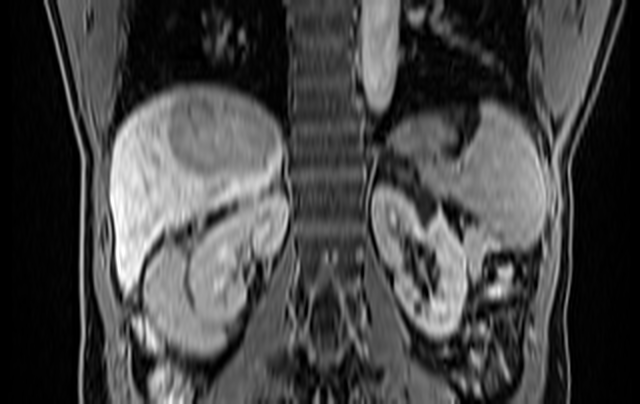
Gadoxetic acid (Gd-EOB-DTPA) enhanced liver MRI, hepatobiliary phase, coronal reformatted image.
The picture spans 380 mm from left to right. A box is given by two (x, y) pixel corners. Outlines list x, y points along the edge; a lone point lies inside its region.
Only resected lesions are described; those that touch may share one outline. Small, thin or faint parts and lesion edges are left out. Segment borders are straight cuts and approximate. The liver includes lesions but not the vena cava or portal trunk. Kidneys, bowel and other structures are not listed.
The liver is seen at outline (175, 86) (216, 86) (219, 91) (234, 91) (247, 101) (256, 101) (279, 127) (281, 170) (260, 196) (229, 201) (210, 211) (193, 211) (184, 221) (165, 226) (163, 236) (145, 253) (135, 286) (123, 292) (116, 266) (114, 213) (110, 210) (114, 137) (121, 121) (153, 96) (162, 96). The spleen occupies outline (483, 101) (508, 106) (529, 132) (539, 167) (539, 210) (543, 213) (531, 246) (508, 241) (484, 211) (463, 201) (454, 190) (464, 175) (464, 157) (484, 119). The liver lesion occupies outline (181, 91) (234, 91) (241, 101) (256, 101) (279, 127) (275, 155) (265, 162) (265, 170) (254, 176) (235, 176) (232, 181) (187, 181) (174, 160) (168, 135) (170, 102), in segment VII, longest diameter 70 mm here, hypointense to the surrounding liver.